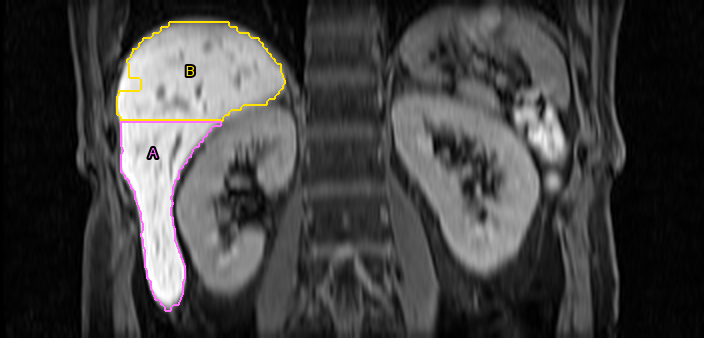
Liver MRI in the hepatobiliary phase after gadoxetic acid, coronal reformatted image, with lettered outlines.
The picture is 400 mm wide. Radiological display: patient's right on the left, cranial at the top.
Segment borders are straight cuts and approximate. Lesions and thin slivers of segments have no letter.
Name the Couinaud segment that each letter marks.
A: S6
B: S7